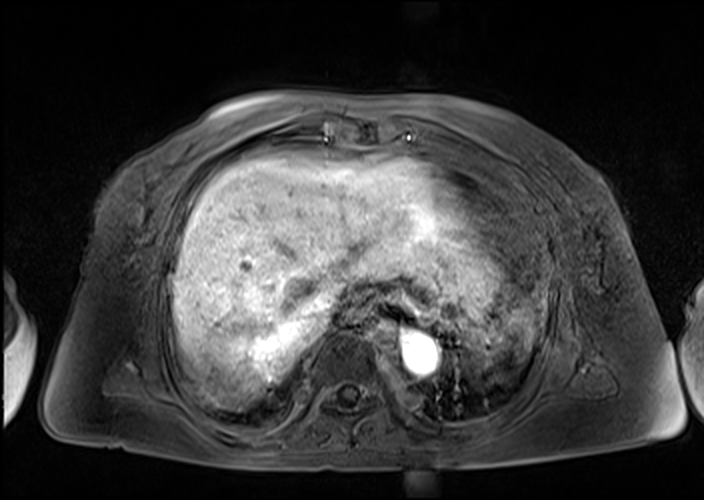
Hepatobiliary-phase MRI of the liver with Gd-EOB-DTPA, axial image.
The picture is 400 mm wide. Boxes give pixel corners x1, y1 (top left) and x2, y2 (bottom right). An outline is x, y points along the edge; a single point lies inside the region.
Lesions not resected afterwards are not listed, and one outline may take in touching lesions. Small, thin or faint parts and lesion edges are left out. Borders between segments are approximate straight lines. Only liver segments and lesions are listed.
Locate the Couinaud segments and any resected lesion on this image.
S1: outline 336,282 343,282 345,287 343,288 343,293 337,298 337,301 331,307 322,307 321,305 312,305 310,303 310,300 322,288 329,288. S2 lies at outline 392,160 419,162 437,172 453,188 463,225 501,276 491,292 483,321 474,321 461,307 448,301 438,284 423,273 406,273 383,283 348,283 340,279 348,166 387,164. S4 occupies outline 266,158 299,158 347,168 341,269 339,281 329,287 253,211 238,201 218,177 240,164. S7 occupies outline 176,302 311,304 325,310 325,325 315,341 277,379 260,389 257,397 243,407 224,409 194,379 188,367 178,341. S8: outline 216,178 315,276 302,277 293,286 293,303 176,301 174,278 184,230 202,192. The liver lesion lies at outline 200,356 217,356 226,366 244,362 253,364 259,372 259,395 243,407 224,409 194,379 194,364, lying in S7, 41 mm across on this slice, hypointense to the surrounding liver.